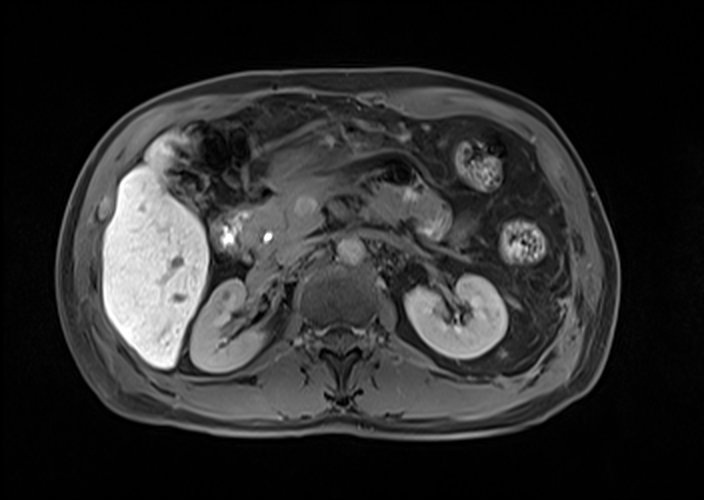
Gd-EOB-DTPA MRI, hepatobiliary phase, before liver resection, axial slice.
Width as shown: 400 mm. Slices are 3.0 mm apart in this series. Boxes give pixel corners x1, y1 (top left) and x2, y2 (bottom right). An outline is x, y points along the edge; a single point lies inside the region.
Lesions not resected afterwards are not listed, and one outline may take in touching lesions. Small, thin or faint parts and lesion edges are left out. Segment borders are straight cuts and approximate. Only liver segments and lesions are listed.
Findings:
- Segment IV (left medial section): outline 174,132 181,134 185,141 175,148 175,161 171,165 168,165 152,149 152,144 160,136 173,134
- Segment V (right anterior section, inferior): outline 148,146 169,166 163,172 163,187 199,218 207,236 209,265 102,265 104,232 114,215 120,180 144,159
- Segment VI (right posterior section, inferior): outline 104,266 207,266 201,301 183,330 175,367 146,363 110,323 102,301